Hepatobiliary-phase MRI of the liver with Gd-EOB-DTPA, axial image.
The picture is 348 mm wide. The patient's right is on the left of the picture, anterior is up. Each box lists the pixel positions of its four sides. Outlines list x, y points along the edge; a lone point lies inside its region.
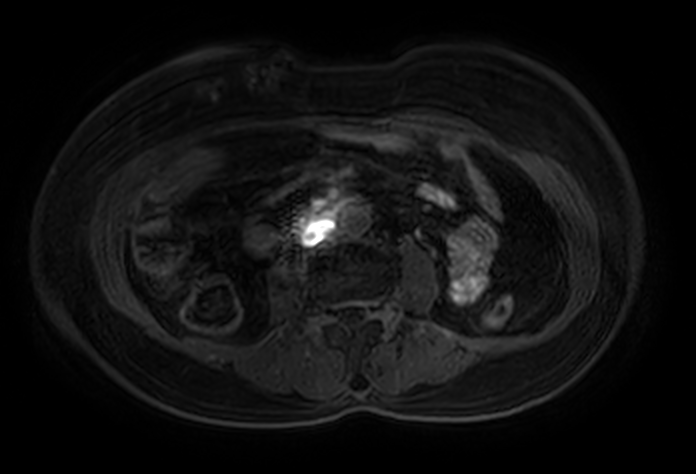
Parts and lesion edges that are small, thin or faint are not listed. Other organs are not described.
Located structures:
- Right paraspinal muscle group (erector spinae): outline (282, 332) (297, 332) (315, 348) (318, 356) (328, 348) (343, 352) (343, 379) (337, 382) (333, 395) (304, 397) (295, 387) (291, 391) (272, 391) (240, 375) (240, 368)
- Left paraspinal muscle group (erector spinae): outline (416, 326) (433, 328) (463, 348) (471, 363) (455, 377) (439, 383) (414, 383) (405, 391) (376, 387) (370, 377) (370, 358) (390, 340)